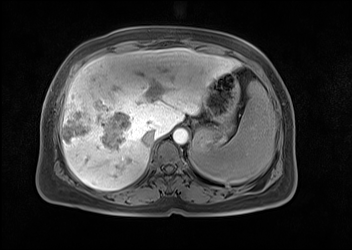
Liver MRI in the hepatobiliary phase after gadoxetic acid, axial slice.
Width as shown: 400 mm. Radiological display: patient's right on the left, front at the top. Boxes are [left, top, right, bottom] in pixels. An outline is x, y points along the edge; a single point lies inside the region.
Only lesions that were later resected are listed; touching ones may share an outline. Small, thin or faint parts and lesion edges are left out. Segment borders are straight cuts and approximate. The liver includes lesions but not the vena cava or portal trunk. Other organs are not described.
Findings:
- Liver: outline 161,48 192,48 199,52 226,55 238,60 240,66 209,85 198,115 185,113 182,121 154,140 153,130 144,133 142,142 149,148 149,156 135,180 115,190 99,190 89,186 72,172 62,152 64,144 60,138 60,113 71,78 85,63 106,53
- Spleen: outline 252,82 259,83 263,88 272,113 273,139 269,156 259,168 242,178 208,174 198,167 192,154 212,152 235,139 248,107 248,87
- Hepatic lesion 1: outline 77,109 82,110 89,116 91,116 92,121 89,124 90,127 85,134 76,135 72,141 67,142 62,137 64,132 63,127 66,123 66,116; lying in segment VIII; measuring 42 mm on this slice
- Hepatic lesion 2: outline 117,111 121,111 129,117 130,126 127,130 121,133 124,138 123,143 116,149 111,149 103,145 100,141 103,127 98,123 98,120 110,112; in segment VIII; longest diameter 46 mm here; darker than the surrounding parenchyma